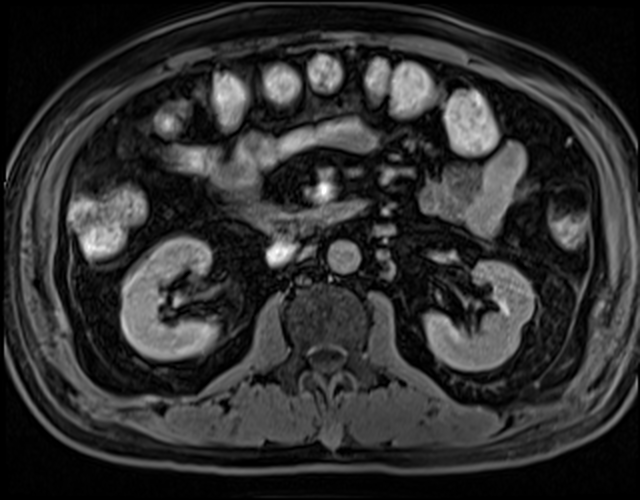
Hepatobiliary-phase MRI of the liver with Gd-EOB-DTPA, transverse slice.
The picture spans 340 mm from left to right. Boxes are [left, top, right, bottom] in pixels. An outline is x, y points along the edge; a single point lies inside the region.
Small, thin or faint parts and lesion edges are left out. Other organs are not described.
Right back muscle group (paraspinal): outline 252,384 277,384 286,396 305,388 319,412 313,431 295,443 266,439 238,445 184,439 158,423 180,406 213,402 227,410 230,398. Left back muscle group (paraspinal): outline 390,382 421,392 433,402 432,412 440,404 459,404 493,410 501,423 479,437 434,437 413,443 382,439 364,445 338,417 342,396 354,386 367,394.